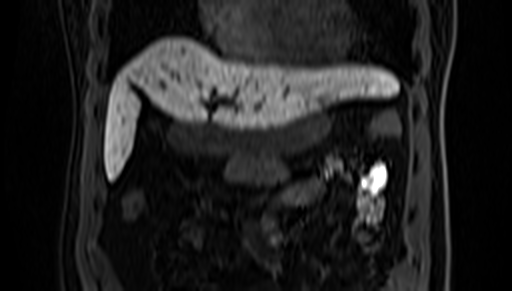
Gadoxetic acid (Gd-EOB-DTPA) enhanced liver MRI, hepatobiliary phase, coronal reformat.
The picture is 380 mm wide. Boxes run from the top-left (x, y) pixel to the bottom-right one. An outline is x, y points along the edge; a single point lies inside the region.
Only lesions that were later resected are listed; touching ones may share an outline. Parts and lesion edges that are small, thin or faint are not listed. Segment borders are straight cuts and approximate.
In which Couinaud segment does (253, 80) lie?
Segment II (left lateral section, superior).
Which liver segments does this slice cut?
Segments II, III, IV, V and VIII.